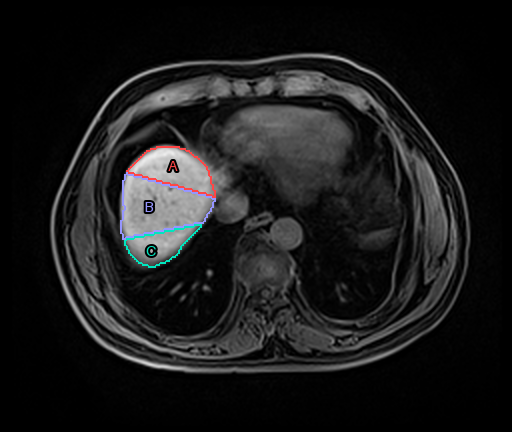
Gd-EOB-DTPA MRI, hepatobiliary phase, before liver resection, axial slice, with lettered outlines.
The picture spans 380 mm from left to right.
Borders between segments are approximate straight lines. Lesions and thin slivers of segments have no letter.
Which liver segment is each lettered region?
A: segment 4
B: segment 8
C: segment 7